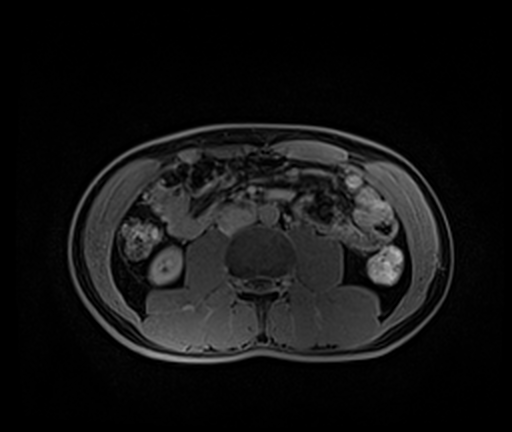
Gd-EOB-DTPA MRI, hepatobiliary phase, before liver resection, transverse slice.
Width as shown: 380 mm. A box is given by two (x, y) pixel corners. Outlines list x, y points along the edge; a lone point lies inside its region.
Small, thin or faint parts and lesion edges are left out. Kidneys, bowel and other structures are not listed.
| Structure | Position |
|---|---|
| right back muscle group (paraspinal) | outline (230, 292) (233, 305) (245, 304) (251, 308) (257, 322) (255, 333) (239, 347) (212, 349) (207, 345) (188, 345) (185, 351) (178, 351) (158, 343) (144, 329) (148, 314) (177, 312) (211, 302) |
| left back muscle group (paraspinal) | outline (298, 284) (307, 288) (322, 302) (347, 304) (369, 312) (379, 320) (379, 331) (357, 345) (312, 343) (305, 349) (292, 349) (285, 343) (274, 341) (268, 333) (270, 312) (272, 308) (282, 304) (289, 306) (292, 303) (292, 290) |